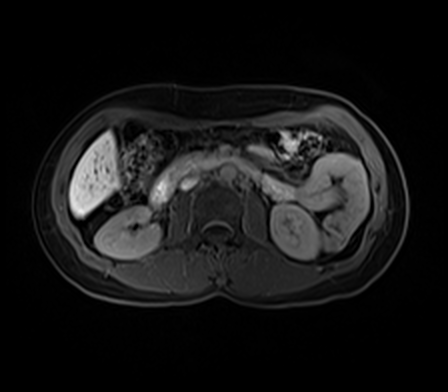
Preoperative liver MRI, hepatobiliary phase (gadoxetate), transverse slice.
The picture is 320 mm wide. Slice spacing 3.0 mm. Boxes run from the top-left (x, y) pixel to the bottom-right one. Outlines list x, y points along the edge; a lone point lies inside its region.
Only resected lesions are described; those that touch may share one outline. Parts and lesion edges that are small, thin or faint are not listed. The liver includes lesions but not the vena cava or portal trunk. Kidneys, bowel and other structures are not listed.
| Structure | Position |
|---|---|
| liver | (70, 132) to (115, 215) |
| right paraspinal muscle group (erector spinae) | (114, 250) to (215, 293) |
| left paraspinal muscle group (erector spinae) | (226, 248) to (319, 295) |